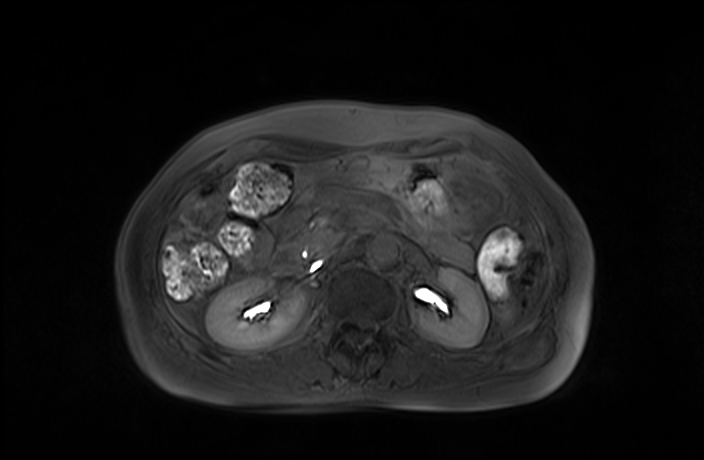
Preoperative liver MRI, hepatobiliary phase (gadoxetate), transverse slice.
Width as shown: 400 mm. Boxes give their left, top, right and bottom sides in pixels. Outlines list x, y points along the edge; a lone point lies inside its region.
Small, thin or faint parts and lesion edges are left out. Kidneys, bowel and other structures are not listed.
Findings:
- Spleen: outline (532, 248) (545, 250) (545, 275) (537, 301) (533, 305) (524, 305) (514, 293) (514, 274) (522, 256) (529, 254)
- Paraspinal muscle group: (301, 365) and (340, 361) and (406, 364)